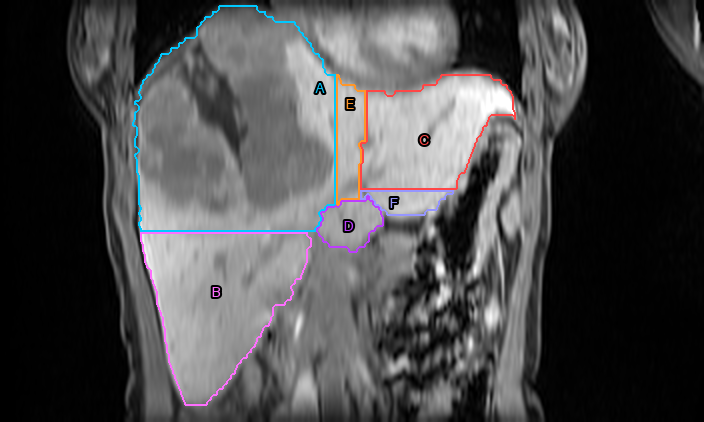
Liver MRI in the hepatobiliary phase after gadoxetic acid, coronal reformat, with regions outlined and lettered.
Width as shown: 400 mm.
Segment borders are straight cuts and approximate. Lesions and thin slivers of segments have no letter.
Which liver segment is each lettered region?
A: Couinaud segment VIII
B: Couinaud segment V
C: Couinaud segment II
D: Couinaud segment I
E: Couinaud segment IV
F: Couinaud segment III